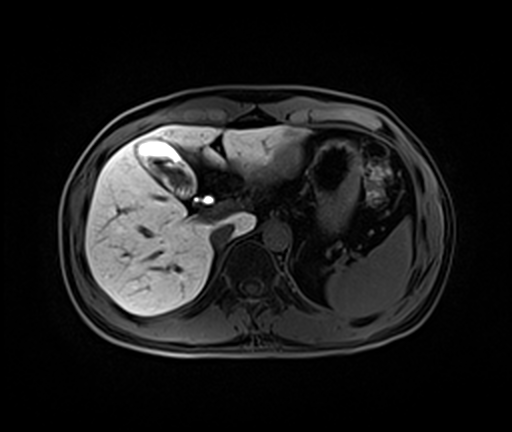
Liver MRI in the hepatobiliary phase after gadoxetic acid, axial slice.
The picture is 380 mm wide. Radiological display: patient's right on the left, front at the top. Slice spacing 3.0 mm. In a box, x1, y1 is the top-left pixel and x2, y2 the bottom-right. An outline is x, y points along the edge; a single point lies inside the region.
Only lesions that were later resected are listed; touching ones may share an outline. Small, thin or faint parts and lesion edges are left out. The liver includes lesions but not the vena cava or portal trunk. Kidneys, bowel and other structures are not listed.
Findings:
- Liver: x1=86 y1=124 x2=311 y2=313
- Spleen: outline 404,220 409,222 407,273 393,299 383,307 365,313 348,313 336,309 326,295 328,280 334,274 351,268 354,262 371,256 388,241 392,232 399,228
- Focal liver lesion: x1=268 y1=142 x2=299 y2=177; 28 mm across on this slice; hypointense relative to the liver